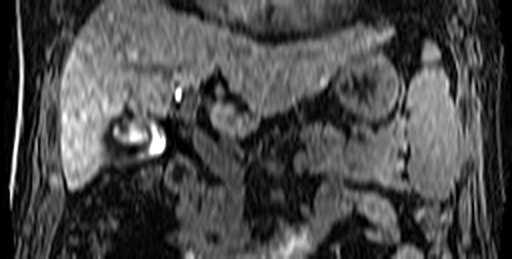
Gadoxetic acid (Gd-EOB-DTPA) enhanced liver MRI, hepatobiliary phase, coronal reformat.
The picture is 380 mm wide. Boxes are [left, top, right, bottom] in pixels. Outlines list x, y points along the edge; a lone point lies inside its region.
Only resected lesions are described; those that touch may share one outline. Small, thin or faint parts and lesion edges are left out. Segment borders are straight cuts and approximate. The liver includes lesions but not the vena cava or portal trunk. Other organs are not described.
The liver occupies outline 104,0 161,0 171,12 267,49 345,28 395,31 348,56 320,88 263,112 242,137 221,133 210,116 221,89 250,112 221,68 198,84 175,84 165,112 127,104 101,134 95,172 70,189 62,164 62,78 76,37. The spleen occupies outline 426,45 433,45 435,49 435,63 447,82 457,126 451,176 445,197 428,197 408,176 412,168 408,163 414,156 414,142 410,136 412,114 408,98 416,74 424,67.
No lesion that was later resected is cut by this slice.